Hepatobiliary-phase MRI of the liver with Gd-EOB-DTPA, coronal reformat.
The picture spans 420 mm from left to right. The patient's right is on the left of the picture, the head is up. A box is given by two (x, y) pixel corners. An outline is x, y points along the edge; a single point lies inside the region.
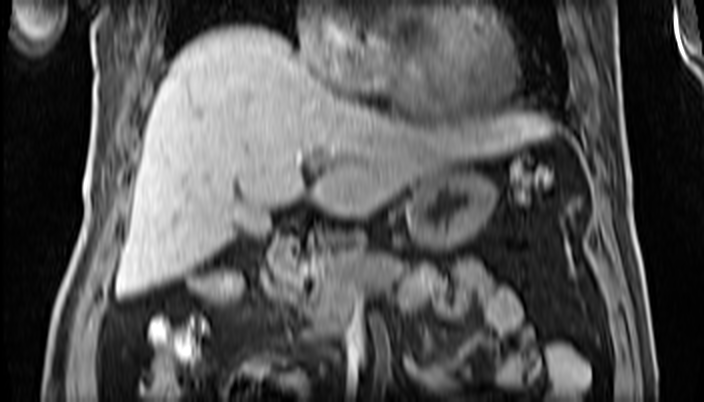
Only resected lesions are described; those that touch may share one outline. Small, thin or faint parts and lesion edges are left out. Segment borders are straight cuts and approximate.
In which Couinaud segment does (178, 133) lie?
Segment VIII.
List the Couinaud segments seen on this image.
Segments II, III, IV, V and VIII.
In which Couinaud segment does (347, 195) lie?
Segment III.
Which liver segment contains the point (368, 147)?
Segment II.